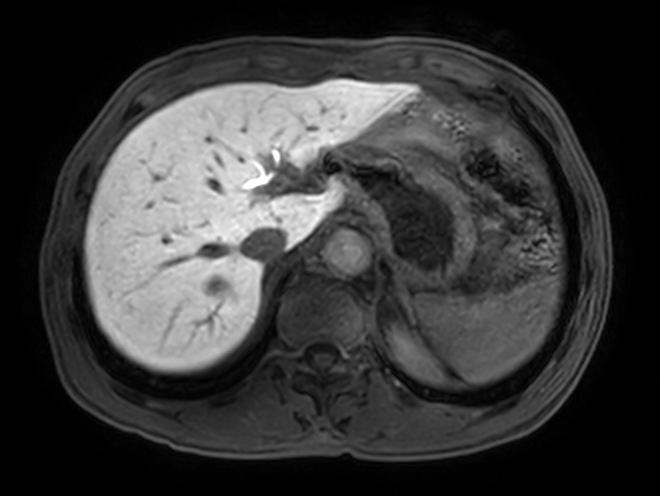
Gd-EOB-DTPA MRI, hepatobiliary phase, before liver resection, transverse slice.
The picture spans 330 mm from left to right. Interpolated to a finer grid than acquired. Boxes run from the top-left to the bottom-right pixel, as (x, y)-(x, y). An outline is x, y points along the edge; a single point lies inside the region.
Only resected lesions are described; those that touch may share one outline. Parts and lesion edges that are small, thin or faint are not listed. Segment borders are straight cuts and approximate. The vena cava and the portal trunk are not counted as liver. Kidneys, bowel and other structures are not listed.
The liver lies at outline (330, 80) (401, 84) (409, 93) (353, 137) (301, 163) (280, 155) (265, 166) (253, 188) (262, 198) (335, 192) (337, 203) (291, 247) (273, 227) (258, 227) (239, 244) (261, 266) (245, 335) (197, 369) (156, 369) (130, 357) (96, 317) (86, 263) (88, 216) (112, 154) (146, 118) (190, 94). The spleen occupies outline (540, 280) (557, 290) (557, 309) (547, 329) (523, 359) (475, 383) (448, 365) (414, 305) (424, 294) (470, 304) (497, 302). Focal liver lesion: outline (210, 276) (219, 276) (227, 280) (229, 282) (229, 289) (227, 291) (218, 291) (217, 293) (206, 293) (202, 289) (202, 284) (204, 280), located in segment VII, measuring 14 mm on this slice, hypointense relative to the liver.